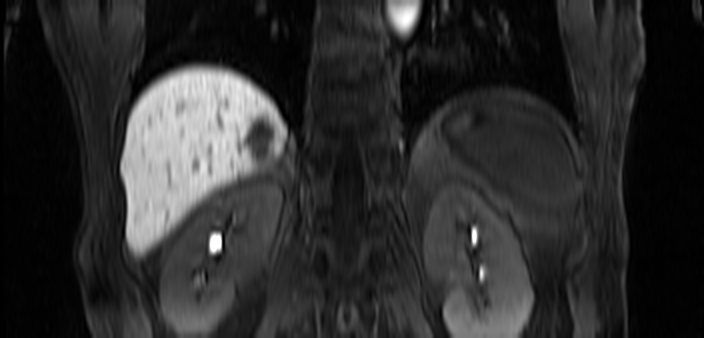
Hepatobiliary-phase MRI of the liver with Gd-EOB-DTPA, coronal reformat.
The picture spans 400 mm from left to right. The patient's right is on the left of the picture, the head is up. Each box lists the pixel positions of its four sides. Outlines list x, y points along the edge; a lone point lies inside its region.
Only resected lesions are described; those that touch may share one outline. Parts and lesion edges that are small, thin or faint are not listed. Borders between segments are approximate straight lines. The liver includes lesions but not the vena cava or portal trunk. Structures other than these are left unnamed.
{"liver": "left=120, top=69, right=287, bottom=258", "spleen": "left=464, top=90, right=577, bottom=231"}
No resected lesion lies on this slice.